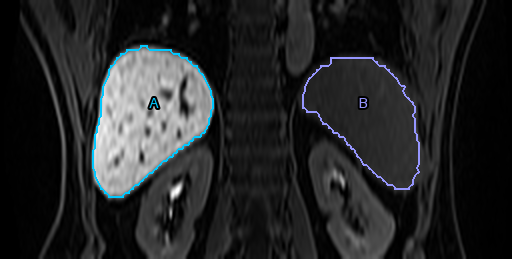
Gadoxetic acid (Gd-EOB-DTPA) enhanced liver MRI, hepatobiliary phase, coronal reformatted image, with regions outlined and lettered.
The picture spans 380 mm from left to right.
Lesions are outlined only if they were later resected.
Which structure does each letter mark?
A: liver
B: spleen